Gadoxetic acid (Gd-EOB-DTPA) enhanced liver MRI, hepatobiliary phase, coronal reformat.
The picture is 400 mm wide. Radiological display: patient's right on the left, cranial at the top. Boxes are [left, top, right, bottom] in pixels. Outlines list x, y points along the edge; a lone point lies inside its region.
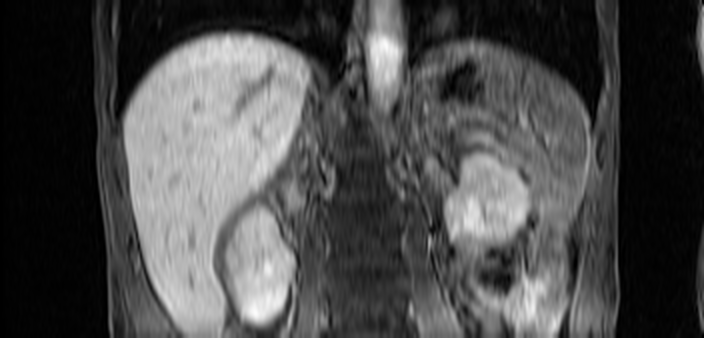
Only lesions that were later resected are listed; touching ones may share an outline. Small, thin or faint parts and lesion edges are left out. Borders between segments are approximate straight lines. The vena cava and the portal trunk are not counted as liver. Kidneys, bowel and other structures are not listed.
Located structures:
- Liver: [124, 26, 309, 337]
- Spleen: outline 529,63 537,64 539,74 558,79 577,101 583,122 581,130 585,133 581,138 583,151 577,165 578,173 565,173 554,157 552,133 546,130 538,114 536,96 528,83 532,77
No lesion that was later resected is cut by this slice.